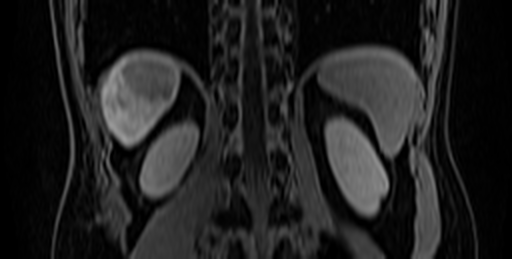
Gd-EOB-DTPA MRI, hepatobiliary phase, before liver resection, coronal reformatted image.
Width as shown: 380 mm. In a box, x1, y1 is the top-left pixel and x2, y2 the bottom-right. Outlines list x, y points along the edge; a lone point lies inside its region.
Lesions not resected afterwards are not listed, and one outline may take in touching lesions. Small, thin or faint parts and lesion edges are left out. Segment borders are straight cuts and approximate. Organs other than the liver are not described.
S6 is seen at outline 104,109 162,109 163,112 155,118 151,128 138,141 134,141 132,145 125,145 112,132 104,116. S7 lies at outline 130,53 157,53 159,57 169,57 175,65 181,65 175,69 179,74 177,91 164,109 104,108 104,86 112,69 122,57 128,57. The liver lesion is seen at outline 132,57 165,57 159,61 161,65 181,65 180,68 173,69 179,75 177,91 172,100 137,100 134,90 128,84 120,83 118,78 122,75 122,65 130,65, in S7, 47 mm across on this slice, darker than the surrounding parenchyma.